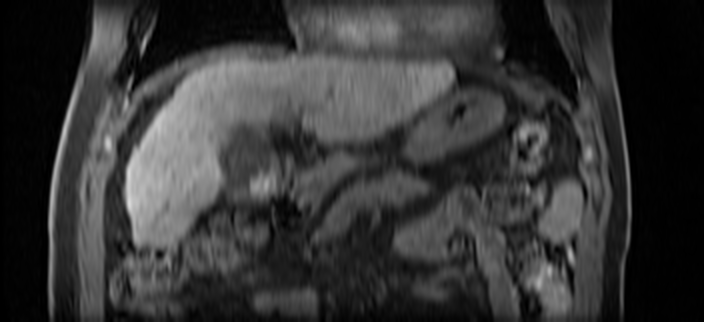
Gd-EOB-DTPA MRI, hepatobiliary phase, before liver resection, coronal reconstruction from the axial series.
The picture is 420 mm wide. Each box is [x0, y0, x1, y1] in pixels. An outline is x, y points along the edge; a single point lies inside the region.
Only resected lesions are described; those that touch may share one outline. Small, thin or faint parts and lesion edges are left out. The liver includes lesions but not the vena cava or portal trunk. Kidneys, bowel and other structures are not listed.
The liver occupies outline 213,55 440,60 453,66 455,79 438,95 418,100 410,115 397,117 396,125 362,140 317,140 314,130 301,130 294,120 227,130 217,147 221,179 215,199 195,212 197,220 185,230 151,235 137,246 124,194 126,167 156,112 187,75 198,74 194,66 205,65. Spleen: [546, 181, 579, 240].
No resected lesion lies on this slice.